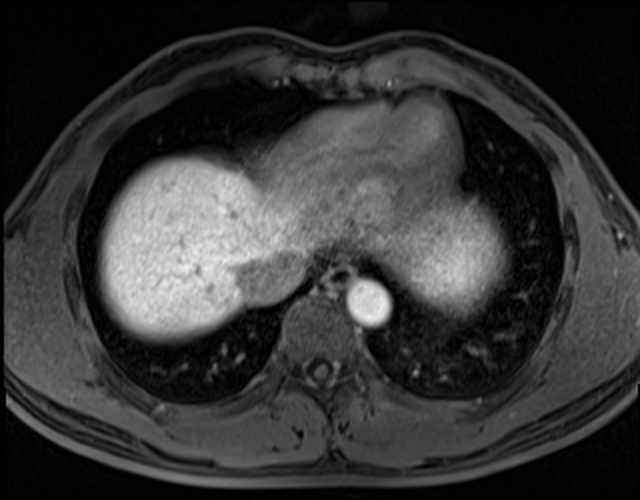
Preoperative liver MRI, hepatobiliary phase (gadoxetate), axial image.
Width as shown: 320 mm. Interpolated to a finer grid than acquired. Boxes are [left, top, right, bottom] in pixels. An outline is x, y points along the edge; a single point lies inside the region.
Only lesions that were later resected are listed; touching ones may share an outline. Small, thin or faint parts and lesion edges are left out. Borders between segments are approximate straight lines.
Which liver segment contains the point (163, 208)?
Segment 8.
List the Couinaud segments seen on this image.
Segments 2, 4, 7 and 8.
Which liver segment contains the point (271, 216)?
Segment 4.
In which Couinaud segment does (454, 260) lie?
Segment 2.